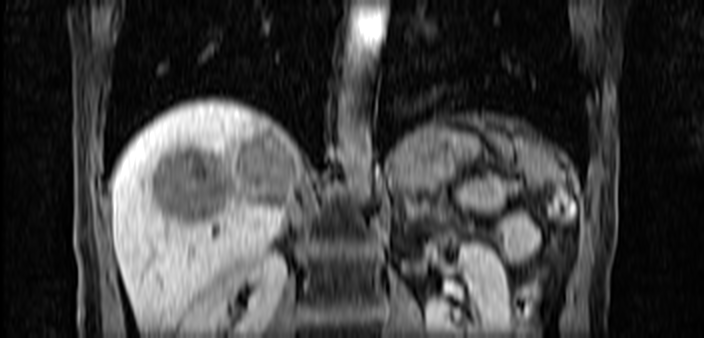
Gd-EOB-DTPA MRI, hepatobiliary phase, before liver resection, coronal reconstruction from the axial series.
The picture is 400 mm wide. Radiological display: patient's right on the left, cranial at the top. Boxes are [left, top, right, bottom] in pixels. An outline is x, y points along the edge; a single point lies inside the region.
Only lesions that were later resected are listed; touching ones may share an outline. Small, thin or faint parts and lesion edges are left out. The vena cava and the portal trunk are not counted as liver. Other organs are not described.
The liver lies at outline 197,100 228,100 231,106 244,106 282,127 301,165 295,175 301,183 291,196 293,204 283,207 287,215 265,252 256,258 237,258 221,268 191,297 173,328 173,337 140,337 114,241 114,180 135,137 159,116 177,106 194,106. The spleen is seen at outline 504,143 511,143 513,148 518,143 535,143 537,148 546,148 547,157 559,165 565,183 540,179 535,184 524,165 518,162 518,152 513,157 502,157 510,151. The liver lesion lies at outline 257,127 282,127 301,165 286,205 245,205 234,195 220,221 185,226 175,216 160,215 150,186 165,148 196,137 199,148 224,153 233,132, 87 mm across on this slice, hypointense to the surrounding liver.